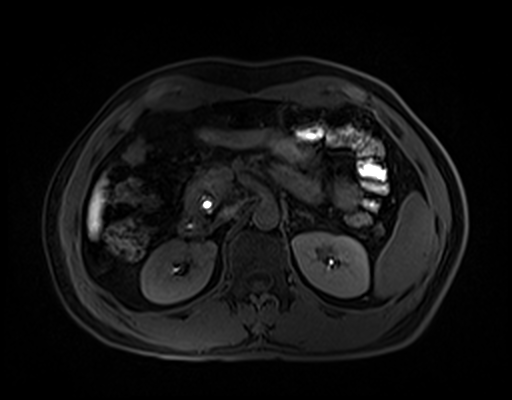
Preoperative liver MRI, hepatobiliary phase (gadoxetate), axial slice.
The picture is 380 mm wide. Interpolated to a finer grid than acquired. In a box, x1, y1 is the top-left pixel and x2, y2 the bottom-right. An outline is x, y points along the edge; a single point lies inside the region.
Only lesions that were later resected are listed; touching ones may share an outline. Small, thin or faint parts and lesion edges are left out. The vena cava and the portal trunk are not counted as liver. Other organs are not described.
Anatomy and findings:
- Liver: outline 96,192 101,198 101,205 99,206 99,223 97,224 97,229 92,231 90,229 90,206 92,205 92,200 94,199 94,194
- Spleen: outline 410,194 421,198 425,206 429,222 425,247 413,277 395,293 380,295 376,289 378,264 400,225 400,212
- Right back muscle group (paraspinal): outline 220,302 225,302 232,314 237,314 242,304 253,304 257,308 259,319 257,323 245,324 247,337 241,341 215,347 182,345 156,337 140,329 134,321 136,318 189,318 198,308
- Left back muscle group (paraspinal): outline 294,302 315,304 338,318 363,318 385,310 383,327 377,335 353,345 318,347 288,341 276,335 280,329 277,323 272,327 264,321 264,310 277,304 277,311 285,312